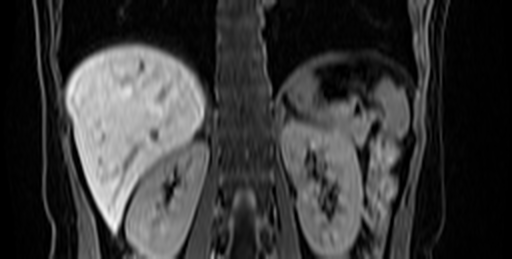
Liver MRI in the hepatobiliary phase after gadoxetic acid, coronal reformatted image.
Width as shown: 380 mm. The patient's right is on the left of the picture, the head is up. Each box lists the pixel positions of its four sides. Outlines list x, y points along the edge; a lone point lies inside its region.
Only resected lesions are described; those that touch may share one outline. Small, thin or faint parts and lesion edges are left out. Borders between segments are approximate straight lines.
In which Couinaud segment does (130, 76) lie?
Couinaud segment VII.
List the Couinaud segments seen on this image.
Couinaud segments VI and VII.
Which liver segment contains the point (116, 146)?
Couinaud segment VI.